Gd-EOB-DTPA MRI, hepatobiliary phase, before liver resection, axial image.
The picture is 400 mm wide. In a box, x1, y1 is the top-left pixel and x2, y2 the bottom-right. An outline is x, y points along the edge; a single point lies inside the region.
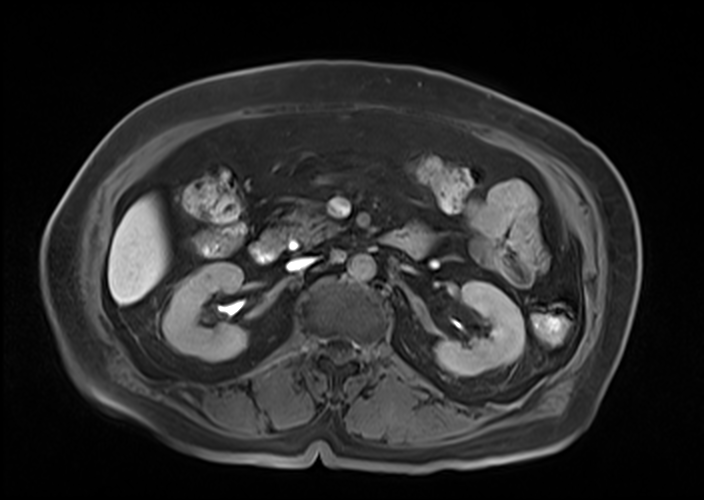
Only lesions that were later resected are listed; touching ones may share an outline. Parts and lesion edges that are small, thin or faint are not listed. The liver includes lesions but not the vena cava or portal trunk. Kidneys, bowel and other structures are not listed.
The liver occupies x1=108 y1=192 x2=169 y2=305. Right back muscle group (paraspinal): x1=202 y1=368 x2=325 y2=431. The left back muscle group (paraspinal) is seen at x1=344 y1=374 x2=471 y2=443.